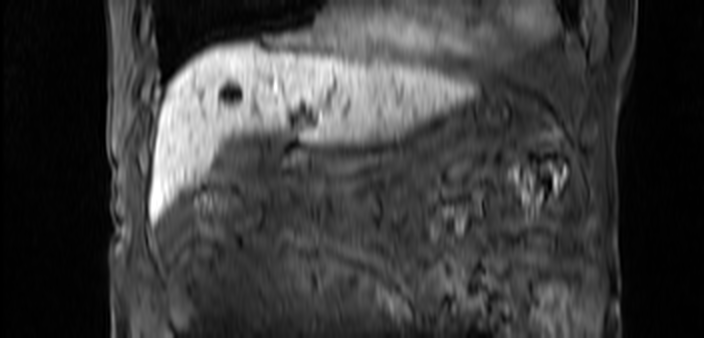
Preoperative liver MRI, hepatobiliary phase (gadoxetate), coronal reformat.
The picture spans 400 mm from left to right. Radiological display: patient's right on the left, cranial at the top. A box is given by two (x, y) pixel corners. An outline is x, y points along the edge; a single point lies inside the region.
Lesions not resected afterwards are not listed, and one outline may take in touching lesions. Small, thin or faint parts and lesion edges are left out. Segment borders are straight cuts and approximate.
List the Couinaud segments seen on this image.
Segments 2, 3, 4, 5 and 8.
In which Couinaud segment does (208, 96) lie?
Segment 8.